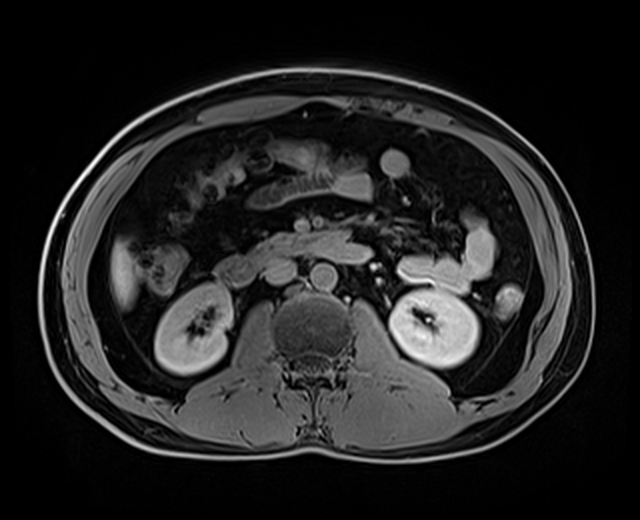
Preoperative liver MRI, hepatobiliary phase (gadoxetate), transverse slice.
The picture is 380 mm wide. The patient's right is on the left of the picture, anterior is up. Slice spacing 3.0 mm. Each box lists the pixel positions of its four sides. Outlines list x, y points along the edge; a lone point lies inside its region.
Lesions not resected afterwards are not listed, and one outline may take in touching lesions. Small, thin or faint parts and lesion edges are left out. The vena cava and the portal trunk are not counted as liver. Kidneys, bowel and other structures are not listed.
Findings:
- Liver: outline (116, 248) (121, 248) (129, 258) (129, 277) (131, 278) (131, 291) (129, 292) (129, 297) (125, 301) (118, 297) (118, 294) (116, 293) (116, 286) (114, 285) (114, 270) (112, 269) (112, 262) (114, 261) (114, 252) (116, 251)
- Right paraspinal musculature: outline (262, 386) (291, 390) (307, 400) (309, 415) (305, 423) (295, 430) (293, 439) (269, 443) (222, 441) (198, 435) (178, 421) (180, 408) (190, 402) (212, 396) (231, 396) (240, 390)
- Left paraspinal musculature: outline (358, 380) (383, 384) (390, 392) (415, 390) (443, 398) (455, 408) (457, 417) (447, 431) (427, 441) (391, 447) (338, 443) (330, 428) (320, 419) (318, 398) (322, 390) (343, 392)